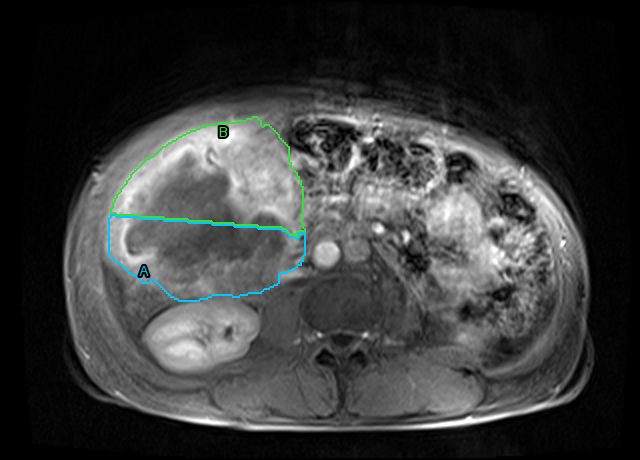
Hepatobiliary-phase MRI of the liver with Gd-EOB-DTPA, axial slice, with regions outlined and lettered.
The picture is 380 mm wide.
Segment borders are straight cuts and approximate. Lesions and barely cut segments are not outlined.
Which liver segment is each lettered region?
A: Couinaud segment VI
B: Couinaud segment V